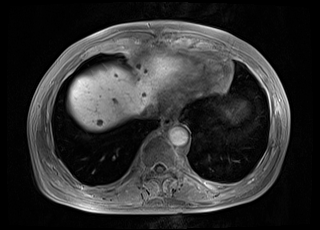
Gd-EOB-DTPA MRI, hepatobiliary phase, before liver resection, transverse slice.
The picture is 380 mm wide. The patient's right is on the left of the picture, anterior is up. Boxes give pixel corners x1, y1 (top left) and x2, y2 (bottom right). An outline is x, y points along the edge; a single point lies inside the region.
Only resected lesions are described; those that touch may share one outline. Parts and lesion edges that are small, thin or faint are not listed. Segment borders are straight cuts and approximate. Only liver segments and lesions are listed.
Located structures:
- Segment II: outline 161,57 174,60 178,65 178,69 174,75 173,80 157,91 151,97 150,101 142,71 145,73 147,67 150,65 151,62 154,59
- Segment IV: outline 110,67 121,69 133,75 136,75 141,71 149,102 142,108 93,74 99,70
- Segment VII: outline 91,117 125,117 123,118 121,120 118,121 116,123 111,125 110,126 108,126 105,128 101,128 100,129 91,129 90,128 88,128 84,125 83,125 76,118 90,118
- Segment VIII: outline 89,75 93,75 107,84 140,107 141,110 128,116 76,117 71,108 69,96 70,89 77,78
No lesion that was later resected is cut by this slice.